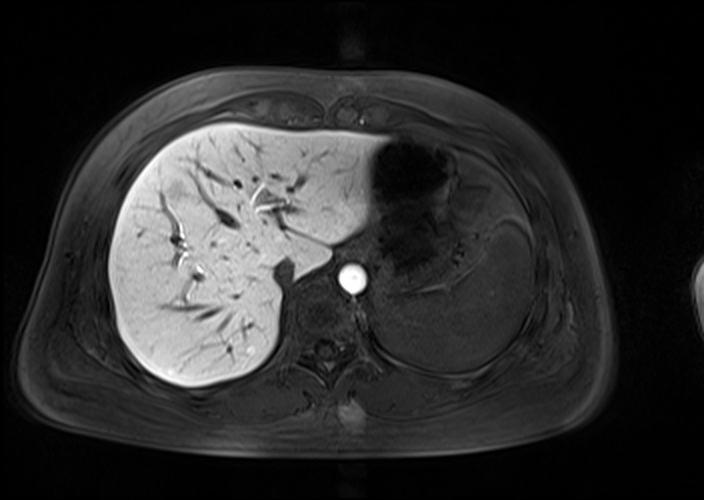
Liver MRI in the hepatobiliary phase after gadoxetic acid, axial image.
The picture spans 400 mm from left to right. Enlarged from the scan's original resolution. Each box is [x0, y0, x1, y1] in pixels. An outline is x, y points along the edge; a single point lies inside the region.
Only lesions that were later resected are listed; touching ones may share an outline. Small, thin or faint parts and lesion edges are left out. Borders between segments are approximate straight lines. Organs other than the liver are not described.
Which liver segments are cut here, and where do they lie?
S1 is seen at outline 286,232 301,234 329,246 331,257 323,265 294,279 294,264 278,253 278,240. S2: outline 266,130 387,136 387,141 376,143 369,152 365,215 351,233 326,245 288,229 280,196 276,195. S4: outline 216,122 265,128 275,193 266,191 263,203 267,213 285,230 277,240 277,247 160,153 178,136. S7 is seen at outline 270,276 281,292 277,335 269,353 253,369 241,375 203,385 180,385 152,373 122,339 118,314. S8: outline 158,154 277,248 281,259 273,266 269,277 116,313 108,275 116,222 134,185 134,178 138,177 144,164. Liver lesion: outline 176,182 181,182 183,188 183,197 181,199 174,199 170,195 170,184, located in S8, 11 mm across on this slice.